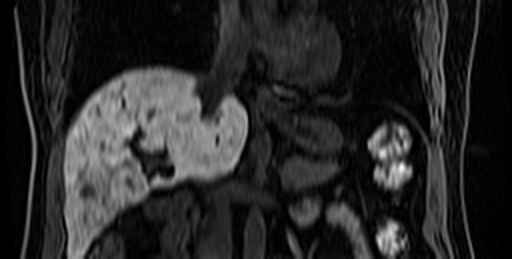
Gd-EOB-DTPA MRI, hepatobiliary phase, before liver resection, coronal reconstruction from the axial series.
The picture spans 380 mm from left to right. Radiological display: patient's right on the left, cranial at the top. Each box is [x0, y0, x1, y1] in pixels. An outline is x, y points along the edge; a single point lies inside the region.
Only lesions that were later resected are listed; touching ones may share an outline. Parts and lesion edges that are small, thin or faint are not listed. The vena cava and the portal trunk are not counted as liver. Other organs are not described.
Located structures:
- Liver: outline 148,65 181,69 195,78 195,95 206,125 214,120 222,98 232,93 247,114 243,148 226,173 198,170 175,181 176,163 167,149 132,145 145,180 158,178 163,184 153,185 145,197 119,209 93,235 83,258 68,258 66,138 93,93 130,69 146,69
- Focal liver lesion: outline 75,170 84,170 87,180 93,183 97,197 93,197 91,201 84,201 84,199 80,197 82,183 76,180 78,175 74,172; measuring 26 mm on this slice; hypointense relative to the liver